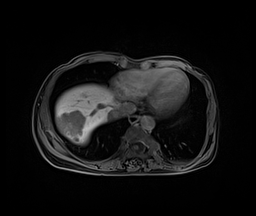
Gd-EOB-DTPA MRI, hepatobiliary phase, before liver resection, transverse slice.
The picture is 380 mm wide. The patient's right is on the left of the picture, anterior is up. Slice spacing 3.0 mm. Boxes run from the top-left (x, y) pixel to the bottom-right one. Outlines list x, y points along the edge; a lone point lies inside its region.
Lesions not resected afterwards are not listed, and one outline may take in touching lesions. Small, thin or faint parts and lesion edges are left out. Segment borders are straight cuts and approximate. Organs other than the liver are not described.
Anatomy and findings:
- Couinaud segment VII: outline 73,88 107,114 105,120 91,130 88,135 87,140 84,143 78,143 73,141 69,137 60,131 56,122 57,102 65,92
- Couinaud segment VIII: outline 88,85 96,85 104,87 110,92 115,105 112,106 107,113 75,88 76,87
- Hepatic lesion: outline 74,110 79,111 80,113 85,117 81,134 77,140 71,135 66,133 57,123 57,118 59,116 63,113 72,112; in Couinaud segment VII; 46 mm across on this slice; hypointense relative to the liver